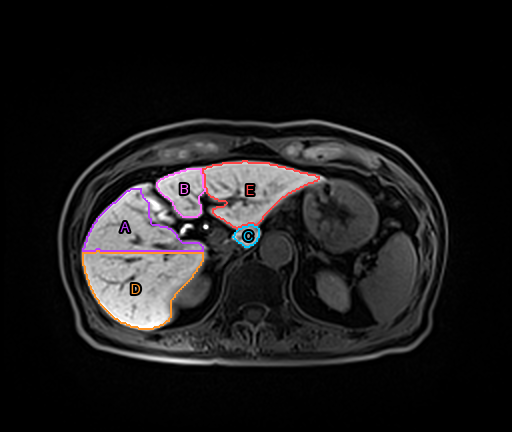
Gd-EOB-DTPA MRI, hepatobiliary phase, before liver resection, axial slice, with lettered outlines.
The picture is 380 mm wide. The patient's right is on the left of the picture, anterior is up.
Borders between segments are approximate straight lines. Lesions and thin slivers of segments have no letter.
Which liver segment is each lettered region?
A: segment 5
B: segment 4
C: segment 1
D: segment 6
E: segment 3